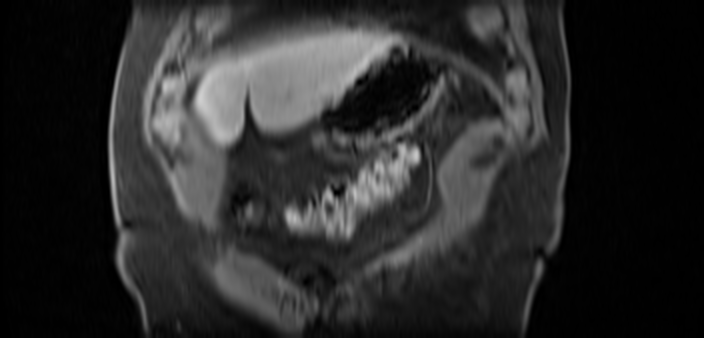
Hepatobiliary-phase MRI of the liver with Gd-EOB-DTPA, coronal reformat.
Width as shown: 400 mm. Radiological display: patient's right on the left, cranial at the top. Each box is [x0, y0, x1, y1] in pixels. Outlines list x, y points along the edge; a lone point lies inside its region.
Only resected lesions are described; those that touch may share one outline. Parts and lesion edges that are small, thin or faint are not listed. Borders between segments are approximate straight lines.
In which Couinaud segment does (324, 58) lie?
Segment II (left lateral section, superior).
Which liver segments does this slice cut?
Segments II, III and IV.